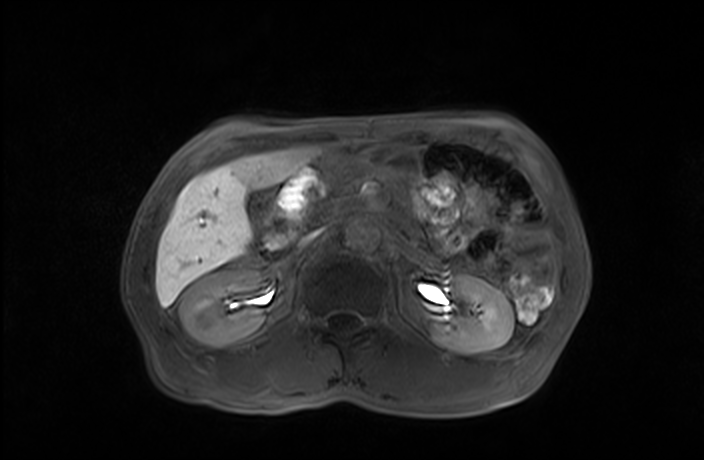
Gd-EOB-DTPA MRI, hepatobiliary phase, before liver resection, axial slice.
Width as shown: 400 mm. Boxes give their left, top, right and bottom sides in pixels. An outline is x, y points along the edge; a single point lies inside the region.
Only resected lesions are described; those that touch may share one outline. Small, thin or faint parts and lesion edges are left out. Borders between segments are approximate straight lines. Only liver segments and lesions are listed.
Segment 4: left=224, top=152, right=319, bottom=191. Segment 5 lies at outline (222, 164) (247, 192) (245, 213) (251, 226) (249, 245) (238, 249) (162, 233) (184, 186) (194, 176). Segment 6: outline (162, 234) (237, 248) (245, 253) (196, 277) (167, 307) (162, 307) (156, 299) (156, 250).